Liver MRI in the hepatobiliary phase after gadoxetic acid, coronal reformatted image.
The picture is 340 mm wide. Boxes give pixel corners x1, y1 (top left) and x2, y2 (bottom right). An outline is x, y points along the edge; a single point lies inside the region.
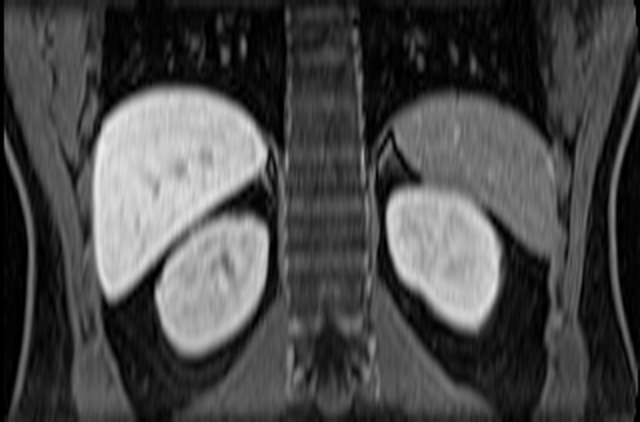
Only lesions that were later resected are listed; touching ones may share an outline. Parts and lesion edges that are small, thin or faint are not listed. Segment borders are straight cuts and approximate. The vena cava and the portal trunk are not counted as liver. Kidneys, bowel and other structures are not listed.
Anatomy and findings:
- Liver: x1=94 y1=86 x2=265 y2=296
- Spleen: x1=396 y1=92 x2=555 y2=256
This slice passes through no resected lesion.